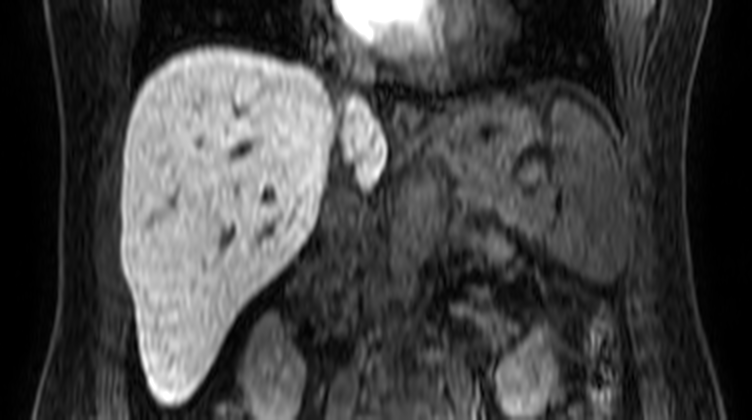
Hepatobiliary-phase MRI of the liver with Gd-EOB-DTPA, coronal reformat.
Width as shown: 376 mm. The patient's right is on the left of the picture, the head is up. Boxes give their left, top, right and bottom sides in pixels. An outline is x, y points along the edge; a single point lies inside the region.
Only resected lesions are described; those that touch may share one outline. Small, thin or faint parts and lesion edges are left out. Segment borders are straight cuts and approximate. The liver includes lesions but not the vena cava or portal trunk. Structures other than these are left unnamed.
Anatomy and findings:
- Liver: left=122, top=48, right=331, bottom=403 and left=340, top=96, right=385, bottom=187
- Spleen: left=554, top=100, right=629, bottom=279
This slice passes through no resected lesion.